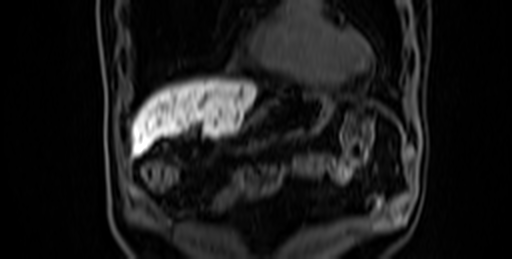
Liver MRI in the hepatobiliary phase after gadoxetic acid, coronal reformatted image.
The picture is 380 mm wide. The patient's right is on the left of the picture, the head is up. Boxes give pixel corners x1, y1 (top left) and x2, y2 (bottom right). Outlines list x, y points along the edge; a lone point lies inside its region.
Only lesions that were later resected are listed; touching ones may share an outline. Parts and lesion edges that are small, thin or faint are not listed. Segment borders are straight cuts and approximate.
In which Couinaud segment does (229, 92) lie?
Couinaud segment II.
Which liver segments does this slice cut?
Couinaud segments II, III and IV.
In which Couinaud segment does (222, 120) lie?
Couinaud segment III.
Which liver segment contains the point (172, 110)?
Couinaud segment IV.
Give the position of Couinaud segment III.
Outline 213,105 246,105 247,106 241,118 241,124 239,128 235,130 234,133 228,133 226,137 207,137 206,136 202,128 202,122 204,118 208,116.